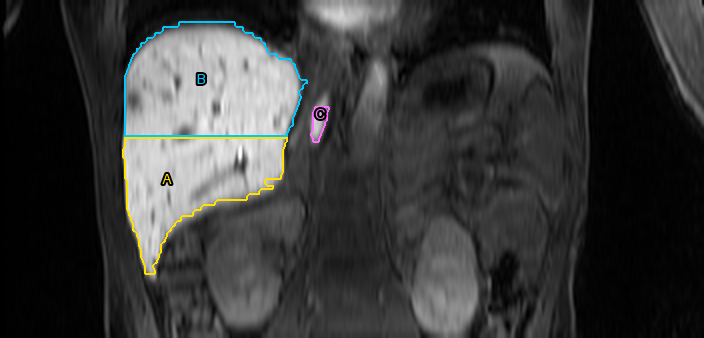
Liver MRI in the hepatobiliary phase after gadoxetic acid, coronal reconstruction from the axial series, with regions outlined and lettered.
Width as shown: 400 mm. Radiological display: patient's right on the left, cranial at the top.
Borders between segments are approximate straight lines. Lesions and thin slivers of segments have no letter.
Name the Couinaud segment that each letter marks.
A: Couinaud segment V
B: Couinaud segment VIII
C: Couinaud segment I